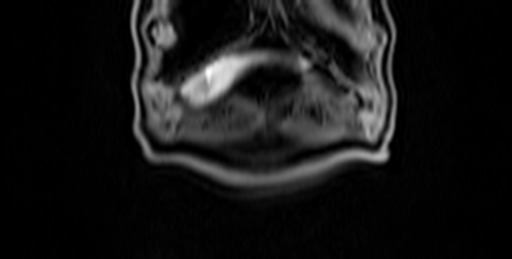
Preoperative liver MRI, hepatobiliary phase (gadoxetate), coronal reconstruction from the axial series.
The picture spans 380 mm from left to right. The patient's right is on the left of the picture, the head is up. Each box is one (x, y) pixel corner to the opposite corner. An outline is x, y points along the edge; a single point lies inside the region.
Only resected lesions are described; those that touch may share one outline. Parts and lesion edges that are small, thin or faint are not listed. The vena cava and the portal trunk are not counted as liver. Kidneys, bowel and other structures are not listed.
The liver occupies (182, 61) to (255, 100).